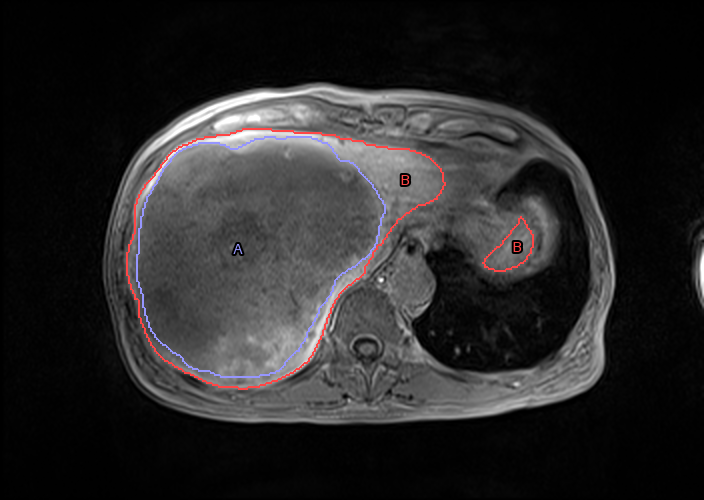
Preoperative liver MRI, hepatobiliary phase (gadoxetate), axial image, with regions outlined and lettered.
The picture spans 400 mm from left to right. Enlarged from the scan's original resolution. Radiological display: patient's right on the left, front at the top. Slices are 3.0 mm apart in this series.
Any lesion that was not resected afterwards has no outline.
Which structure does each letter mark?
A: liver lesion (later resected)
B: liver